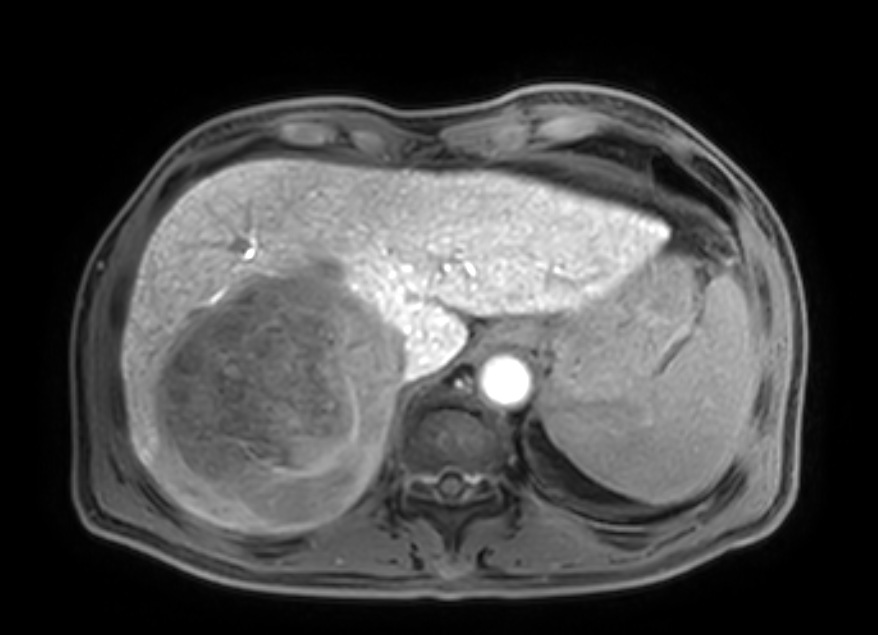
Preoperative liver MRI, hepatobiliary phase (gadoxetate), axial slice.
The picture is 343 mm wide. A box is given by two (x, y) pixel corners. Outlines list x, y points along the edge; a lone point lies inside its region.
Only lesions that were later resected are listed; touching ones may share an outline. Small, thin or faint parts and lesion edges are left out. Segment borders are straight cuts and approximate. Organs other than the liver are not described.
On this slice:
- Segment I: (433, 334)
- Segment II: (481, 243)
- Segment IV: (335, 207)
- Segment VII: (273, 442)
- Segment VIII: (215, 269)
- Lesion: (156, 261)-(404, 531); lying in segment VII, extending into segment VIII; measuring 108 mm on this slice